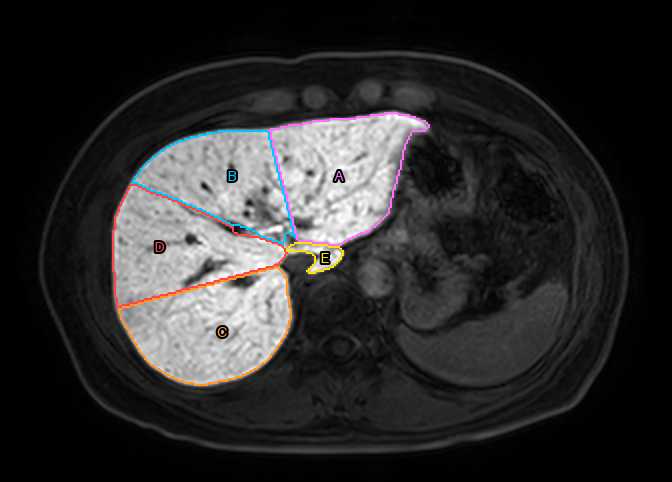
Gd-EOB-DTPA MRI, hepatobiliary phase, before liver resection, axial image, with lettered outlines.
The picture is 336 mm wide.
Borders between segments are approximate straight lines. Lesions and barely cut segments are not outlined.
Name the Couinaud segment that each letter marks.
A: segment II (left lateral section, superior)
B: segment IV (left medial section)
C: segment VII (right posterior section, superior)
D: segment VIII (right anterior section, superior)
E: segment I (caudate lobe)